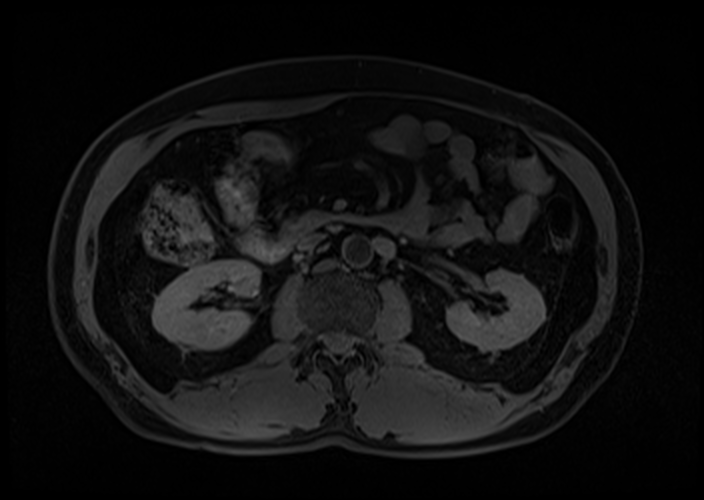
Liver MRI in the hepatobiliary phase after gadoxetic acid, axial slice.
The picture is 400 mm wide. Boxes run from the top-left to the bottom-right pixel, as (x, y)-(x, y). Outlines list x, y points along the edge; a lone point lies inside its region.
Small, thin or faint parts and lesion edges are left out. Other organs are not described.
Anatomy and findings:
- Right paraspinal muscle group: (176, 366)-(335, 435)
- Left paraspinal muscle group: (346, 366)-(503, 439)